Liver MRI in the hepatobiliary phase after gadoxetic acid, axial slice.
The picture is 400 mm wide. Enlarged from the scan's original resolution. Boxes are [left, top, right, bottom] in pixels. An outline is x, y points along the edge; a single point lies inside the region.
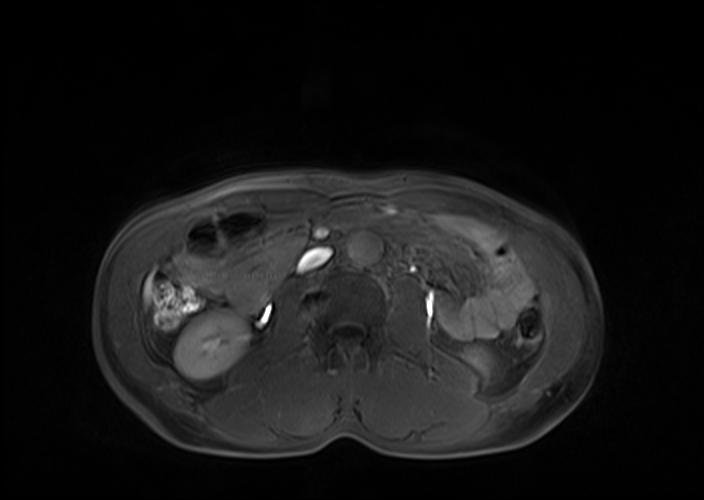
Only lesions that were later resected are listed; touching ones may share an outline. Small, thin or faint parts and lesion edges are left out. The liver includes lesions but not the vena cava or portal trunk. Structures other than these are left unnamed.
{"right paraspinal musculature": "(299, 400)", "left paraspinal musculature": "(392, 401)"}